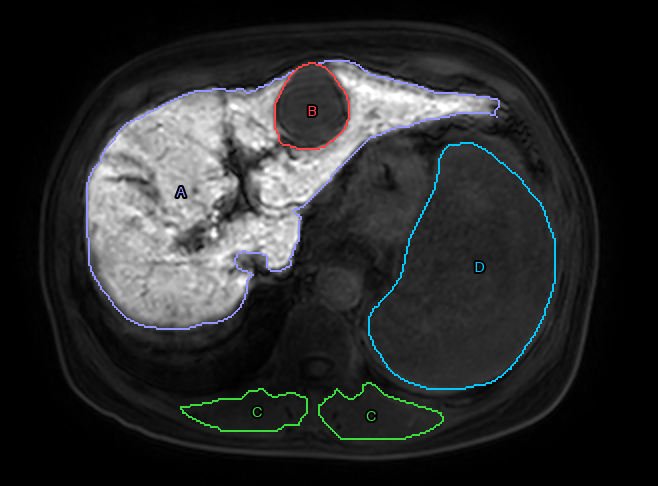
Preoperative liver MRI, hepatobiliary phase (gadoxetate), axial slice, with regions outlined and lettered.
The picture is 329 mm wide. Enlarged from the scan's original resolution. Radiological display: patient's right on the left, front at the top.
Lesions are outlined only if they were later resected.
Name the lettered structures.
A: liver
B: liver lesion (later resected)
C: back muscle group (paraspinal)
D: spleen